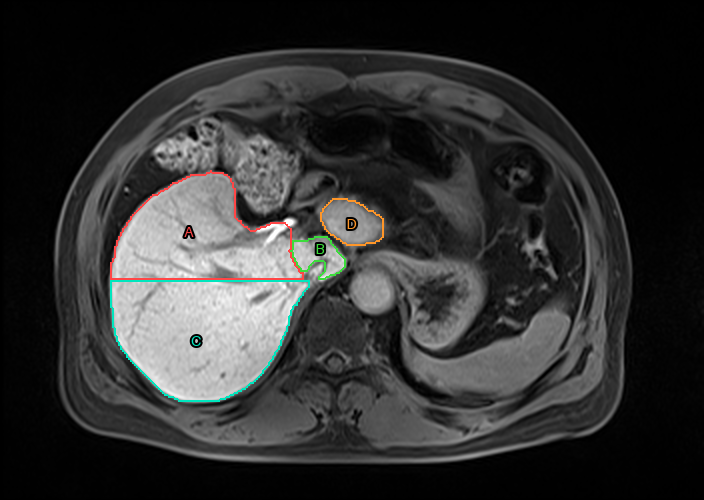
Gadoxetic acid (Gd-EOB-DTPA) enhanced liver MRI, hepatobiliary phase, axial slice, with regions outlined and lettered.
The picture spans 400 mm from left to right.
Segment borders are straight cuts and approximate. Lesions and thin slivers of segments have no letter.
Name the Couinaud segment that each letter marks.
A: S5
B: S1
C: S6
D: S3